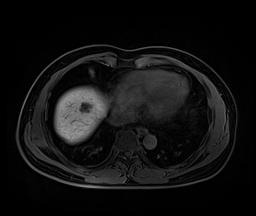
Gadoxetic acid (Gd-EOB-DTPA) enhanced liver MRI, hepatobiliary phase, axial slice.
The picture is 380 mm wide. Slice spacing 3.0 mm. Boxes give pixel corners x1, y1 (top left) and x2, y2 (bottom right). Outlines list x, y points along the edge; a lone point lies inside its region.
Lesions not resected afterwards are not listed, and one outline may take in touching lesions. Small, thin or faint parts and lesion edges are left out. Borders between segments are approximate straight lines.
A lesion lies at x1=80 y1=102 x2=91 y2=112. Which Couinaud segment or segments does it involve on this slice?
Segment VIII, partly also segment IV.
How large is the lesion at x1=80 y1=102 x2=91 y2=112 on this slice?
About 19 mm.
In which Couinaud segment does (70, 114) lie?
Segment VIII.
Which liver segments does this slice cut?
Segments IV, VII and VIII.